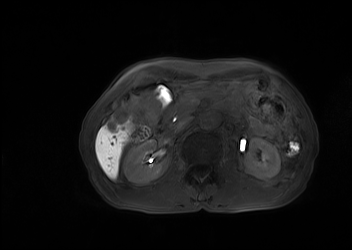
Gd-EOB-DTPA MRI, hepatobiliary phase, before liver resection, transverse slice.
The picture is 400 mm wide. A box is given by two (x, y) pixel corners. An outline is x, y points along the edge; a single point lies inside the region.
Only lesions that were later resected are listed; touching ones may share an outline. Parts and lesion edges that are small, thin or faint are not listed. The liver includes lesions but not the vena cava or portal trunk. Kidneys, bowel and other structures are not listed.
The liver is seen at outline (148, 92) (154, 93) (154, 98) (160, 103) (160, 110) (151, 121) (140, 123) (133, 122) (133, 132) (128, 138) (127, 142) (120, 149) (117, 160) (117, 173) (115, 176) (110, 177) (105, 172) (96, 152) (96, 140) (99, 131) (117, 109). The right paraspinal muscle group lies at (166, 193). The left paraspinal muscle group lies at (236, 193). Hepatic lesion: outline (148, 92) (153, 92) (154, 98) (160, 103) (160, 110) (154, 119) (148, 122) (137, 123) (134, 121) (133, 117) (130, 116) (125, 122) (119, 125) (119, 132) (111, 132) (108, 128) (108, 123) (113, 118) (114, 112) (124, 104), longest diameter 67 mm here, hypointense relative to the liver.